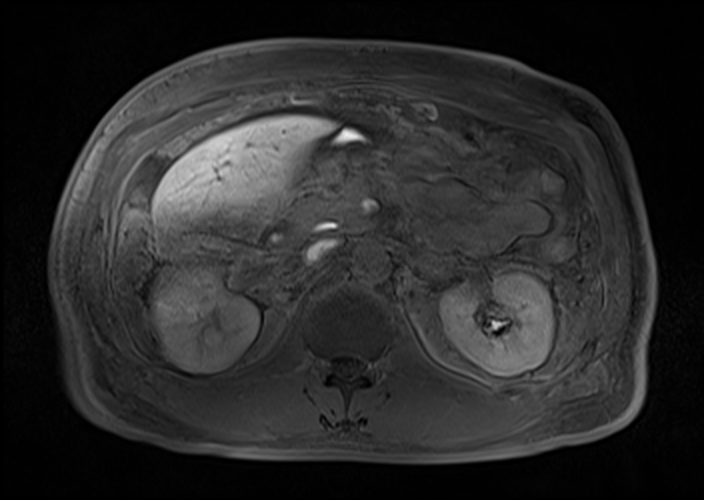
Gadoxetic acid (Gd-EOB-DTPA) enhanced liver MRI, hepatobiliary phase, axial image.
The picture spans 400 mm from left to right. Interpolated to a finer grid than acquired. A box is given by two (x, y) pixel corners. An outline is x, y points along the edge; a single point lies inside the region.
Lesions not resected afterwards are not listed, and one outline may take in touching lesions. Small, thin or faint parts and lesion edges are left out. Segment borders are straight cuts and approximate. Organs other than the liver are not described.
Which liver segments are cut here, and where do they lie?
Segment V: outline (292, 114) (311, 114) (341, 125) (329, 135) (316, 139) (301, 154) (290, 181) (250, 120). Segment VI: outline (246, 122) (253, 124) (289, 178) (291, 185) (287, 193) (267, 209) (246, 211) (233, 219) (212, 215) (152, 225) (150, 204) (162, 176) (190, 150) (205, 144) (212, 136).
No resected lesion lies on this slice.